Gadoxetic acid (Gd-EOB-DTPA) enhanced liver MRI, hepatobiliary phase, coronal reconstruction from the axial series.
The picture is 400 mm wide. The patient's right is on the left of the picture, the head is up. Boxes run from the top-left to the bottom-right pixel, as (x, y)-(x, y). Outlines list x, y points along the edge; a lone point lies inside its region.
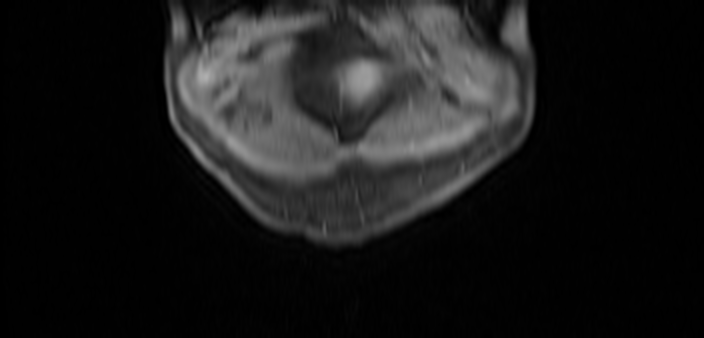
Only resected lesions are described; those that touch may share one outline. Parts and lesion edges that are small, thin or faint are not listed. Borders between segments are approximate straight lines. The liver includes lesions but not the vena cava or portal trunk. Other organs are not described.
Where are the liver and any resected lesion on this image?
The liver occupies outline (347, 63) (385, 64) (385, 67) (381, 68) (379, 72) (381, 74) (386, 74) (387, 77) (379, 78) (377, 83) (371, 83) (368, 89) (363, 89) (356, 105) (353, 105) (352, 101) (346, 98) (346, 91) (344, 89) (338, 88) (338, 85) (344, 85) (346, 83) (346, 80) (341, 78) (340, 75) (348, 72) (346, 67).